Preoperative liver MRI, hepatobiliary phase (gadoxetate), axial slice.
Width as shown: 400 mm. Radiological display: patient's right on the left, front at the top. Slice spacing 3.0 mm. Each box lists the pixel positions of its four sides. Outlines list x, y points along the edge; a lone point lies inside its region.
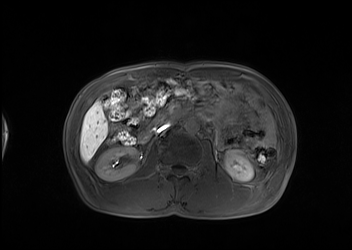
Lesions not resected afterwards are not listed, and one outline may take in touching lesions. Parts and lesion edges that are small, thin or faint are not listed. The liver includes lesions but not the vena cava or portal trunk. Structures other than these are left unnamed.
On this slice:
- Liver: left=80, top=100, right=108, bottom=163
- Right paraspinal muscle group (erector spinae): left=103, top=180, right=172, bottom=211
- Left paraspinal muscle group (erector spinae): left=181, top=181, right=252, bottom=212